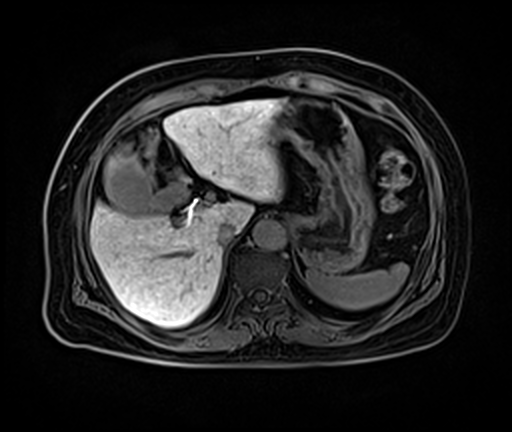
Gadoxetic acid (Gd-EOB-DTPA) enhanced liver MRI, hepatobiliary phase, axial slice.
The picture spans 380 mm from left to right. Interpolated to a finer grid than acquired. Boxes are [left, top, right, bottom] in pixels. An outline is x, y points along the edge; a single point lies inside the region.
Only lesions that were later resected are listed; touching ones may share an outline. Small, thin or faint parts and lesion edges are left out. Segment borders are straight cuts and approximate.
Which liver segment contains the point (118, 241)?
S5.
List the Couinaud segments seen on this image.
S1, S3, S5 and S6.
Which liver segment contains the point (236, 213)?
S1.